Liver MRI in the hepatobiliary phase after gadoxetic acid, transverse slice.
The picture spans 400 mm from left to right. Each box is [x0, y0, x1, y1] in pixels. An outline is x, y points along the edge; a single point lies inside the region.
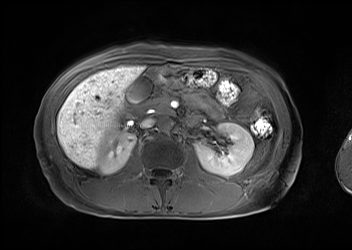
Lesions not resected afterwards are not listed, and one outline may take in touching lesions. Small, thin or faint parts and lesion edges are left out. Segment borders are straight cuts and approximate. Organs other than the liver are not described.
Segment V (right anterior section, inferior) lies at outline 123,66 145,66 145,67 124,91 118,105 118,109 114,110 73,95 69,95 82,80 103,70. Segment VI (right posterior section, inferior): [55, 95, 115, 167].
No resected lesion lies on this slice.